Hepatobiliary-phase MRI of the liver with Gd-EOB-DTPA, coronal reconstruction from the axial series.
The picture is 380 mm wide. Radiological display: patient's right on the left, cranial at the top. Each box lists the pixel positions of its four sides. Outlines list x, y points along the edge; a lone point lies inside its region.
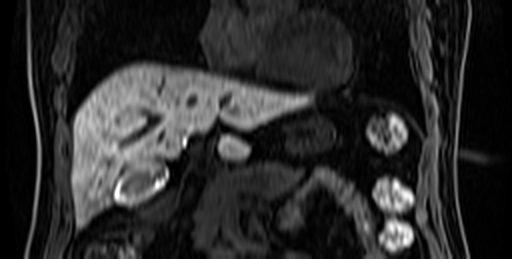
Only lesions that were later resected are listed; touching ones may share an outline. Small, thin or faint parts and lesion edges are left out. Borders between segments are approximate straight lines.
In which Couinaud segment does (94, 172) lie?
Couinaud segment V.
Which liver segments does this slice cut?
Couinaud segments I, II, IV, V and VIII.